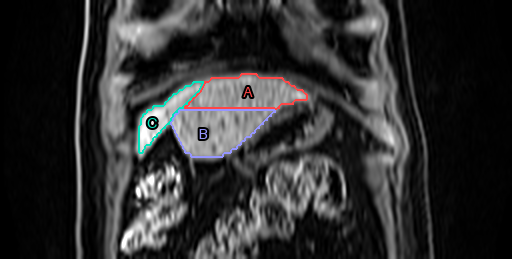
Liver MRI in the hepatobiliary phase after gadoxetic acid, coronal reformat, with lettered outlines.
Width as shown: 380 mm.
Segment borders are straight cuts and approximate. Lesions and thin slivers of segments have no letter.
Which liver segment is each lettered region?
A: segment II (left lateral section, superior)
B: segment III (left lateral section, inferior)
C: segment IV (left medial section)